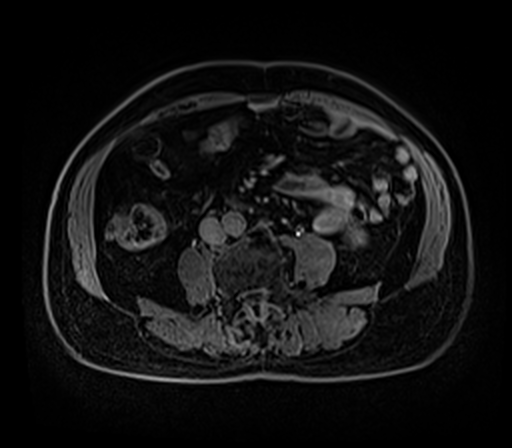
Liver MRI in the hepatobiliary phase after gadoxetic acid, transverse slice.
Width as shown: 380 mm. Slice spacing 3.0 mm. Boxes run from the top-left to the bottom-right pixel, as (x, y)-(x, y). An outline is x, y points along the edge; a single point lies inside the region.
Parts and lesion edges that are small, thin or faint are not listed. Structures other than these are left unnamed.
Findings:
- Right paraspinal muscle group (erector spinae): (146, 314)-(243, 357)
- Left paraspinal muscle group (erector spinae): (272, 306)-(367, 353)